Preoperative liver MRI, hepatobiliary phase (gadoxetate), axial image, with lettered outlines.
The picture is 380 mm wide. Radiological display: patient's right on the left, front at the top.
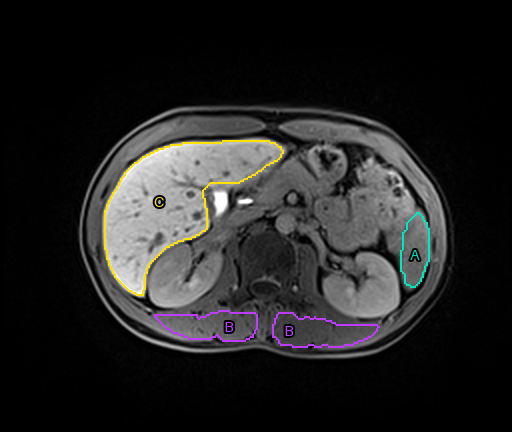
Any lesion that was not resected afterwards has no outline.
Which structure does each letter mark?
A: spleen
B: paraspinal musculature
C: liver